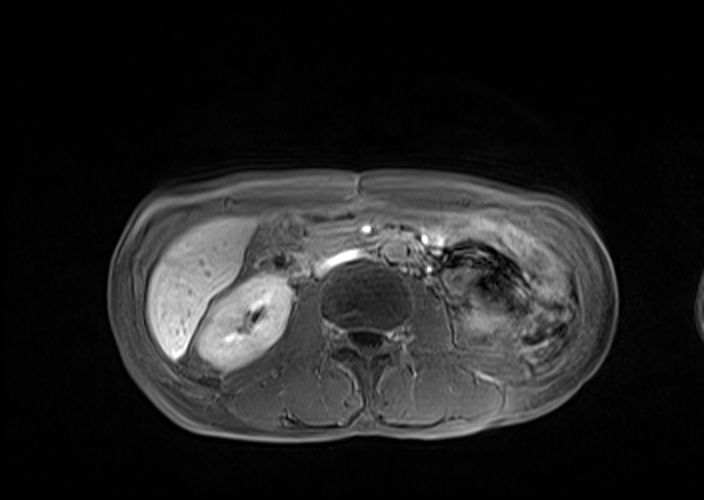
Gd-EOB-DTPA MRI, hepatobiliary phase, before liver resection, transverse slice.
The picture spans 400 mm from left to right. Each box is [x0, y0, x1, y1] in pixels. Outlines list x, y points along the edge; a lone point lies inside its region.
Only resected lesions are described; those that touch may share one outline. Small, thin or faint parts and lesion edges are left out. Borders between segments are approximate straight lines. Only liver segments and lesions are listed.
{"segment V": "[148, 218, 257, 319]", "segment VI": "outline 206,306 203,315 199,318 193,330 193,335 187,342 185,353 177,359 168,357 160,347 150,327 150,320 173,316 174,314 181,314 182,312 189,312", "liver lesion": "[182, 312, 195, 323]; in segment VI; 8 mm across on this slice"}